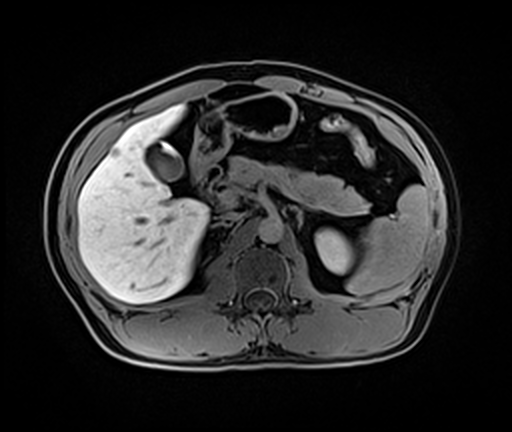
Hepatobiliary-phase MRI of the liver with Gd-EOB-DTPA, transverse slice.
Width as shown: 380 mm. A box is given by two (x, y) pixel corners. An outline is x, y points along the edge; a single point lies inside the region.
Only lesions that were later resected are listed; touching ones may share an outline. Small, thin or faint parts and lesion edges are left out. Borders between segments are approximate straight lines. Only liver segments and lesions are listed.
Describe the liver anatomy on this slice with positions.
Couinaud segment IV: outline (174, 106) (183, 108) (181, 115) (167, 128) (165, 133) (156, 137) (151, 143) (144, 143) (130, 131) (134, 124) (147, 120) (156, 114) (161, 114). Couinaud segment V lies at outline (128, 130) (147, 144) (143, 150) (143, 161) (153, 177) (169, 188) (171, 199) (189, 198) (203, 204) (207, 208) (205, 217) (80, 221) (78, 200) (84, 184) (122, 134). Couinaud segment VI is seen at outline (156, 218) (205, 218) (203, 231) (195, 244) (191, 258) (189, 277) (177, 291) (155, 301) (132, 303) (118, 299) (100, 285) (82, 259) (78, 241) (80, 222) (129, 222). The lesion lies at outline (112, 148) (117, 148) (119, 153) (117, 155) (112, 155), in Couinaud segment V, longest diameter 6 mm here, hypointense to the surrounding liver.